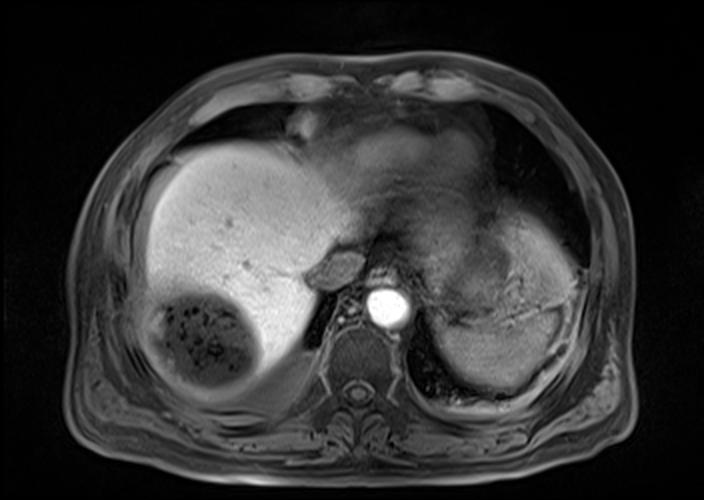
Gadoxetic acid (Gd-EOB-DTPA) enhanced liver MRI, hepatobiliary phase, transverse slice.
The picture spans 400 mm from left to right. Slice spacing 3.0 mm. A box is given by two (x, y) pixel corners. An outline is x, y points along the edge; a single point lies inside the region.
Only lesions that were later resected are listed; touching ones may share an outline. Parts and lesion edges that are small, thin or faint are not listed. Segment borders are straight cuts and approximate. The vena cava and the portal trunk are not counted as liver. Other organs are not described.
Anatomy and findings:
- Liver: (142, 144)-(347, 401)
- Spleen: (446, 318)-(553, 381)
- Lesion: (142, 276)-(261, 395); in segment VII; 76 mm across on this slice; hypointense relative to the liver